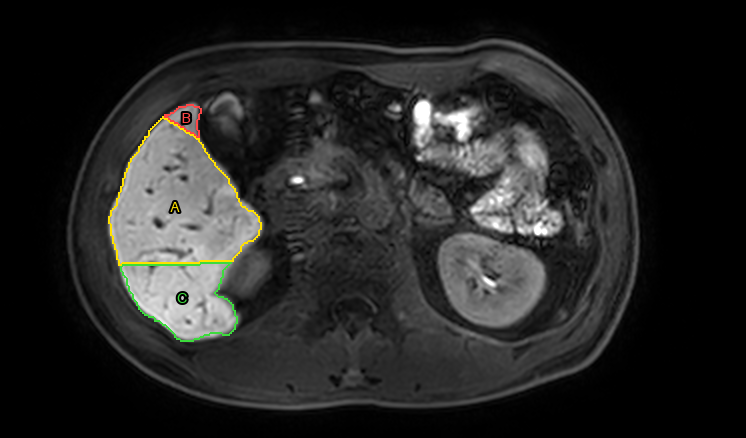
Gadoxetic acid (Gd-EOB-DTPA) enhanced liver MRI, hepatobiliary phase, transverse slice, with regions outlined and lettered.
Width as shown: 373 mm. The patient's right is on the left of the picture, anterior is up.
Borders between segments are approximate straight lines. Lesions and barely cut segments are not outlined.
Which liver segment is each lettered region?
A: Couinaud segment V
B: Couinaud segment IV
C: Couinaud segment VI